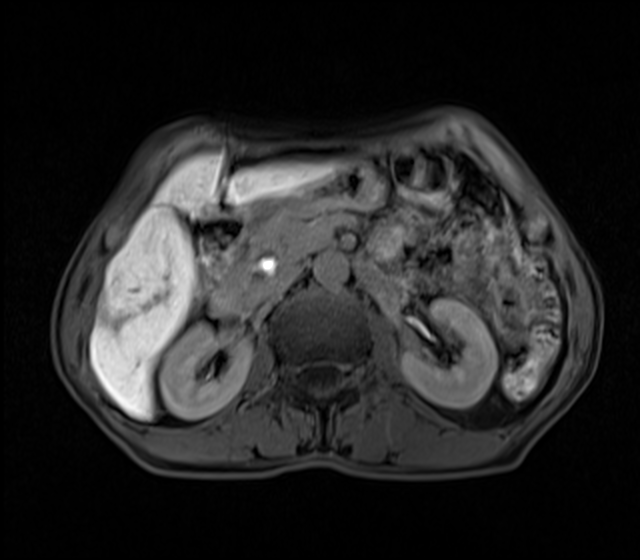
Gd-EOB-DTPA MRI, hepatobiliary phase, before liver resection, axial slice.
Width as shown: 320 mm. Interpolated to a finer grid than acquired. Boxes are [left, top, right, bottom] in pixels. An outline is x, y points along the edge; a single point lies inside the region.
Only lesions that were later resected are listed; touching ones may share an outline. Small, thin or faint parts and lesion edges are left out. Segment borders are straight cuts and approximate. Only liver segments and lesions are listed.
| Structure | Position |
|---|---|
| Couinaud segment III | [226, 162, 335, 205] |
| Couinaud segment IV | [158, 152, 223, 209] |
| Couinaud segment V | [98, 194, 193, 295] |
| Couinaud segment VI | [90, 292, 189, 419] |
| lesion | [96, 284, 127, 335]; located in Couinaud segment VI; 27 mm across on this slice; hypointense to the surrounding liver |